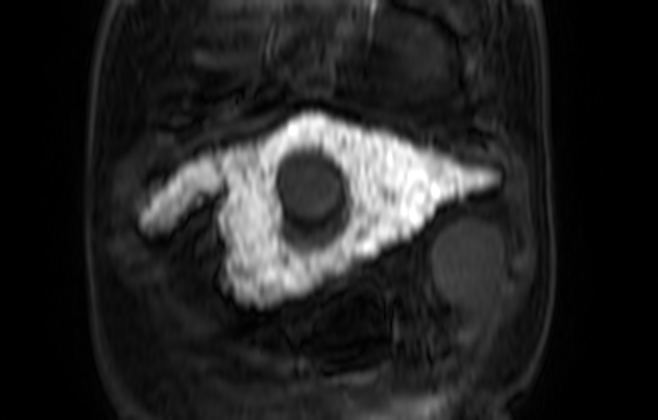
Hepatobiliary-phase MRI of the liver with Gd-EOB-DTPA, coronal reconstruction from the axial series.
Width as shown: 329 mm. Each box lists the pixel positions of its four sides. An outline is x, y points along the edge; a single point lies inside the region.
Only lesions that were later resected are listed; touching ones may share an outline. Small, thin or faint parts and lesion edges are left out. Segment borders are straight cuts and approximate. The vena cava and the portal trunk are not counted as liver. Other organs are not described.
The liver lies at outline (299, 112) (456, 152) (445, 158) (499, 182) (437, 203) (424, 231) (381, 247) (380, 259) (353, 259) (308, 295) (241, 307) (222, 278) (232, 249) (214, 226) (224, 187) (185, 203) (176, 227) (134, 221) (164, 206) (152, 202) (156, 189) (179, 164) (262, 144). The spleen occupies outline (447, 228) (480, 228) (499, 241) (491, 246) (501, 249) (503, 262) (489, 277) (493, 286) (484, 303) (455, 303) (436, 294) (432, 257) (436, 237) (444, 236). The lesion lies at outline (295, 148) (318, 148) (343, 169) (349, 181) (349, 222) (342, 235) (319, 249) (324, 255) (299, 255) (300, 249) (282, 238) (286, 209) (278, 194) (276, 173) (284, 153), in segment III, partly also segment II, measuring 56 mm on this slice, darker than the surrounding parenchyma.